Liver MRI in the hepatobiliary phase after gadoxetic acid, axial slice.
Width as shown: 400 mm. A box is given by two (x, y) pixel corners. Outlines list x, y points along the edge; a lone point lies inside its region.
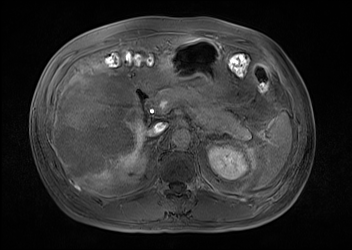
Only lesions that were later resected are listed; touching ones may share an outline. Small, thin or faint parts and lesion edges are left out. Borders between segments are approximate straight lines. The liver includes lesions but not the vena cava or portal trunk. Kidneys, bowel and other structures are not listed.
The liver occupies outline (95, 71) (103, 71) (112, 75) (116, 75) (120, 79) (126, 81) (134, 90) (143, 116) (144, 142) (142, 149) (133, 164) (116, 181) (98, 187) (89, 187) (75, 180) (66, 170) (53, 147) (52, 134) (55, 125) (56, 108) (65, 87) (75, 77). Spleen: outline (284, 113) (288, 117) (288, 127) (290, 128) (290, 146) (288, 147) (288, 152) (283, 159) (282, 165) (272, 176) (270, 181) (257, 187) (257, 180) (259, 179) (263, 169) (263, 149) (271, 138) (272, 125) (275, 123) (277, 118). The paraspinal muscle group (erector spinae) is seen at (146, 208) and (182, 209) and (206, 208). Liver lesion: outline (95, 71) (118, 76) (122, 83) (128, 83) (133, 92) (134, 115) (128, 127) (134, 132) (135, 147) (113, 168) (85, 180) (84, 177) (74, 177) (62, 162) (56, 144) (56, 120) (59, 102) (66, 89) (83, 81) (87, 73), lying in Couinaud segment V, longest diameter 126 mm here.